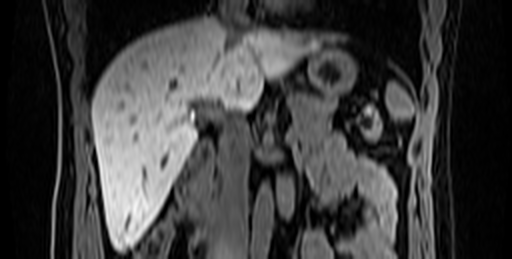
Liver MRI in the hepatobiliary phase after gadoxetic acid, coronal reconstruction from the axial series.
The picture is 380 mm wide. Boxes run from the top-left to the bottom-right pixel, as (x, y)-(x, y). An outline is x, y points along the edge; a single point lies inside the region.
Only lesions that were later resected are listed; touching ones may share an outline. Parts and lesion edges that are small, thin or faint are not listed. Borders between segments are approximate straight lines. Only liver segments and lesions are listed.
Couinaud segment I: outline (241, 40) (246, 40) (251, 51) (255, 53) (263, 81) (263, 87) (253, 108) (249, 108) (247, 112) (242, 112) (240, 108) (230, 108) (220, 99) (230, 53). Couinaud segment II lies at outline (249, 32) (272, 32) (274, 36) (320, 36) (323, 43) (314, 52) (304, 52) (302, 56) (298, 56) (278, 76) (262, 76) (258, 57) (244, 39). Couinaud segment V is seen at outline (93, 101) (185, 101) (193, 114) (191, 124) (197, 130) (197, 136) (155, 217) (126, 250) (116, 249) (106, 221) (98, 150) (92, 124). Couinaud segment VIII occupies outline (201, 16) (206, 20) (214, 20) (223, 29) (223, 47) (229, 49) (229, 59) (219, 96) (214, 100) (94, 100) (100, 78) (122, 49) (132, 45) (147, 32) (163, 28) (165, 24) (179, 24) (181, 20) (199, 20).
No lesion that was later resected is cut by this slice.